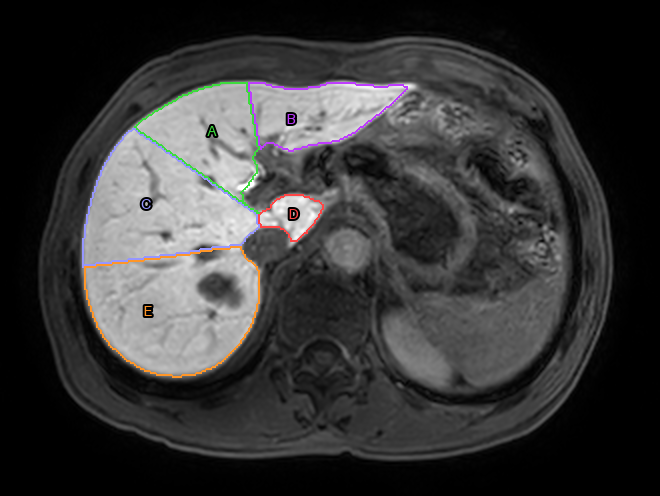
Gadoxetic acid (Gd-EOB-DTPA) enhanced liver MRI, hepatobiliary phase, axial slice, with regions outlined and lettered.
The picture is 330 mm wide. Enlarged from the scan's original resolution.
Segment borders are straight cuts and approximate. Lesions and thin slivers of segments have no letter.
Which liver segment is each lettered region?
A: segment IV
B: segment III
C: segment VIII
D: segment I
E: segment VII